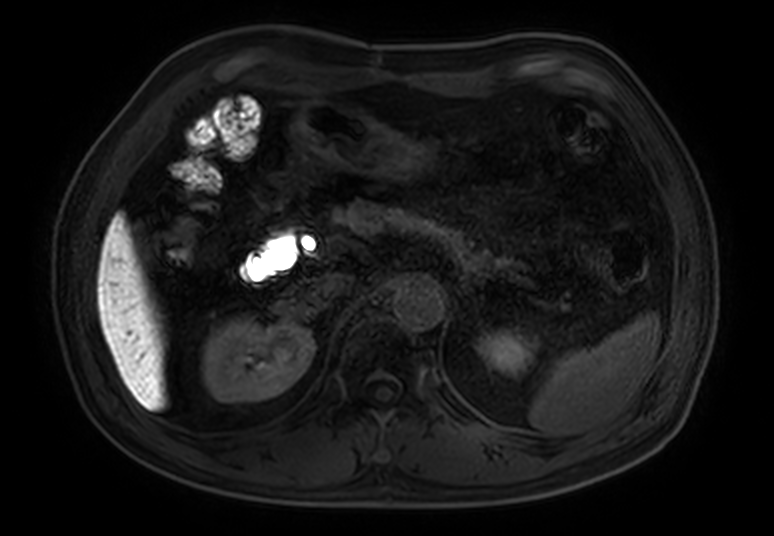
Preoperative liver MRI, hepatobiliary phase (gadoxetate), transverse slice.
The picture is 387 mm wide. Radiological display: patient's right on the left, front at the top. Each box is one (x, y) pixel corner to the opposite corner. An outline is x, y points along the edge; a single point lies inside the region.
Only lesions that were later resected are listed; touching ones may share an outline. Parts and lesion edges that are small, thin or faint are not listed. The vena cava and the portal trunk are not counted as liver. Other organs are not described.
{"liver": "(98, 214) to (157, 409)", "spleen": "outline 650,312 661,322 653,363 613,417 571,435 554,435 530,423 530,400 560,358 584,348 589,352 606,336", "right paraspinal muscle group (erector spinae)": "(220, 414) to (375, 485)", "left paraspinal muscle group (erector spinae)": "(388, 404) to (541, 479)"}